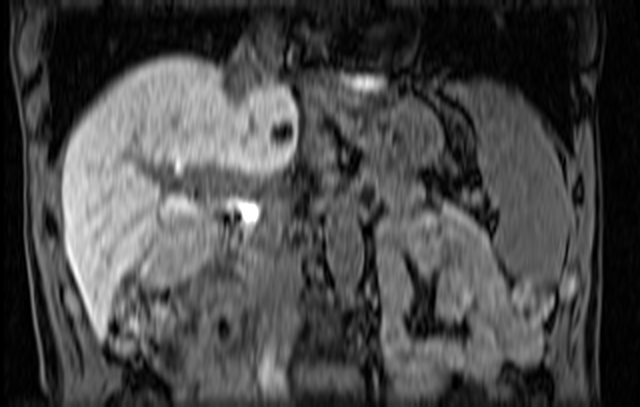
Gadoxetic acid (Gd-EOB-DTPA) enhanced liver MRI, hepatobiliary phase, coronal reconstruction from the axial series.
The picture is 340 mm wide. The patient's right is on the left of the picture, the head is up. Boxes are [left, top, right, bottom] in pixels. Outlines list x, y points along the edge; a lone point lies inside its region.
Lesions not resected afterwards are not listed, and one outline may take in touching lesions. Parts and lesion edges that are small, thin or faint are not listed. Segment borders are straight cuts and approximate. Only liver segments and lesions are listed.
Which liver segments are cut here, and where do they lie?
Segment 1 is seen at outline 269,79 275,85 287,86 297,114 297,145 289,162 274,174 241,174 238,169 223,169 218,163 218,154 232,108 238,107 251,90 257,85 266,85. Segment 2 is seen at outline 353,73 386,73 387,77 383,83 387,89 350,89 348,84 342,83 342,80 350,79. Segment 5: outline 64,170 165,170 173,181 195,187 183,196 199,210 197,219 177,219 174,225 157,227 109,301 102,344 92,332 94,323 66,252. Segment 8 occupies outline 156,57 199,57 219,69 221,94 231,111 223,125 217,163 177,163 174,169 64,169 68,142 84,114 117,79.
No resected lesion lies on this slice.